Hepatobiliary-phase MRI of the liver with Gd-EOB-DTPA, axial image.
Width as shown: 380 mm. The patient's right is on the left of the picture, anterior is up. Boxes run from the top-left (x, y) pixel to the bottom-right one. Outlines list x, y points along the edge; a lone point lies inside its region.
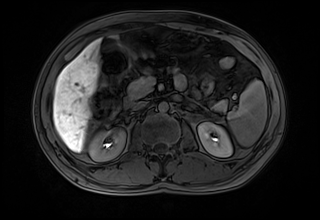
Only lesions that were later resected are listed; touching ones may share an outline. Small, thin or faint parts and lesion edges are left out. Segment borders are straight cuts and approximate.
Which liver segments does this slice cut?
S5 and S6.
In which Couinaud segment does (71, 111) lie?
S6.
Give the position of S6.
Outline 56,90 81,91 90,94 88,98 89,115 85,124 82,145 79,151 71,149 56,128 54,121 54,98.